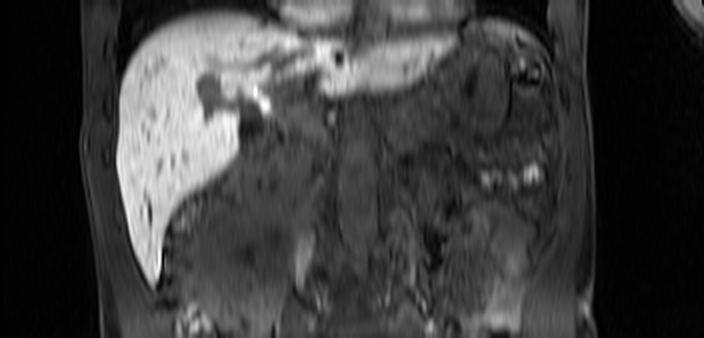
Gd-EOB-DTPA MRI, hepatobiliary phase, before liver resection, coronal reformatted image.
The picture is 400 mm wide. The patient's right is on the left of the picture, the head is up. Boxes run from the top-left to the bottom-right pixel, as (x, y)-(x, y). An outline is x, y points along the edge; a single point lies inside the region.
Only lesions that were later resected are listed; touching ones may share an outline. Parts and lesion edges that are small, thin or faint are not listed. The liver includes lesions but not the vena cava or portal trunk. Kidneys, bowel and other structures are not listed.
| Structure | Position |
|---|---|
| liver | outline (188, 11) (245, 11) (301, 42) (374, 48) (448, 37) (451, 46) (394, 89) (359, 83) (323, 94) (310, 69) (275, 73) (260, 94) (229, 99) (235, 157) (181, 196) (149, 284) (116, 167) (120, 91) (146, 38) |
No lesion that was later resected is cut by this slice.